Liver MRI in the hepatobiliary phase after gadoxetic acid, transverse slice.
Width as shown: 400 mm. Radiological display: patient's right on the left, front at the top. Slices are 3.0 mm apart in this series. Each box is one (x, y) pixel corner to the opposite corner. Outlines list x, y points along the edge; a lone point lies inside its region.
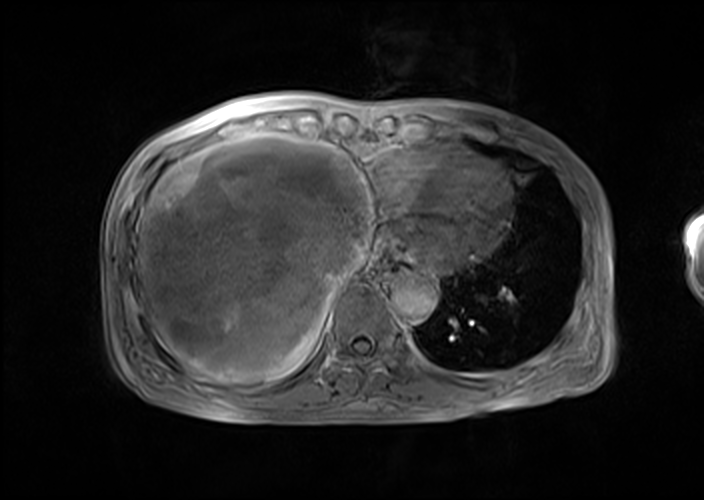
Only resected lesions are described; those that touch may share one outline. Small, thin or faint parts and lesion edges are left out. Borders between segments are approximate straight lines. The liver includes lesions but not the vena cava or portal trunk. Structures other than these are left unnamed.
Anatomy and findings:
- Liver: (138, 130) to (375, 383)
- Hepatic lesion: (146, 138) to (367, 371); lying in segment 8, extending into segments 7 and 4; longest diameter 144 mm here; hypointense relative to the liver